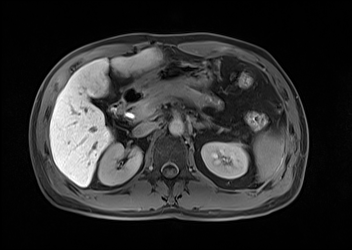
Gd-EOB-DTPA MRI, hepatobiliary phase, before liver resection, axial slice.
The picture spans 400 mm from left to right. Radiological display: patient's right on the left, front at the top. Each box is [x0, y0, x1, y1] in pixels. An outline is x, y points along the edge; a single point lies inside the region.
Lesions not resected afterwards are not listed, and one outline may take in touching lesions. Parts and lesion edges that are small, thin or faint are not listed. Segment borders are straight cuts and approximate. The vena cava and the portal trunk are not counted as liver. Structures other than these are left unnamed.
The liver occupies [50, 57, 115, 187] and [111, 47, 161, 74]. Spleen: [253, 136, 282, 177]. The right paraspinal muscle group (erector spinae) occupies [96, 182, 168, 209]. The left paraspinal muscle group (erector spinae) is seen at [174, 181, 250, 208].